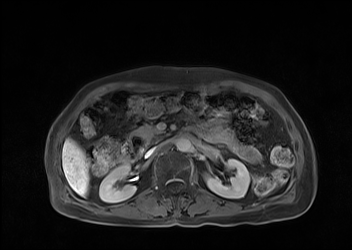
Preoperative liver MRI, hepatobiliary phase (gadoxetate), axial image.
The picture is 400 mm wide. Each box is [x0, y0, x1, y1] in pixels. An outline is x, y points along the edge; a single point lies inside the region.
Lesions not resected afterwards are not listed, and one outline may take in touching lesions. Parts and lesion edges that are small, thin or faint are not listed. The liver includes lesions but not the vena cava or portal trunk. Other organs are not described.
The liver lies at outline 67,137 69,137 85,155 88,169 88,187 85,196 80,195 72,188 63,169 62,148. The right back muscle group (paraspinal) occupies outline 150,198 156,198 159,204 163,199 169,199 172,208 170,211 168,209 166,211 165,216 154,215 146,218 127,217 112,212 112,210 116,208 135,204 140,200. The left back muscle group (paraspinal) occupies outline 197,197 207,197 217,201 220,207 234,204 240,206 240,208 225,215 210,215 206,210 193,216 182,207 182,199 191,200 194,204.
No lesion that was later resected is cut by this slice.